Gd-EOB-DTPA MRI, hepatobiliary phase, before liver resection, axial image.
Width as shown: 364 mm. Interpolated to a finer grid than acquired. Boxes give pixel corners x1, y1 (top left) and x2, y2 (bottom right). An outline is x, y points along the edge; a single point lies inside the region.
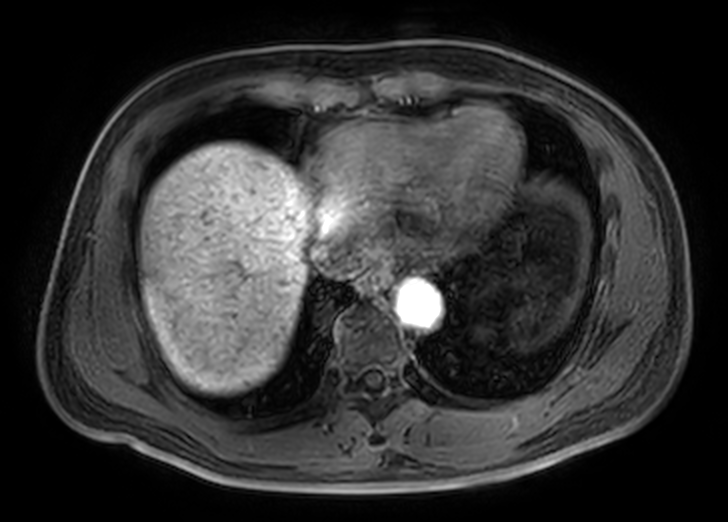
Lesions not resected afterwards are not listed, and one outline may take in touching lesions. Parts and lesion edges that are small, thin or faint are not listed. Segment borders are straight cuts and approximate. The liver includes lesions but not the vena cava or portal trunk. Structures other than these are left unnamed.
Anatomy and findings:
- Liver: x1=142 y1=144 x2=305 y2=391
No resected lesion lies on this slice.